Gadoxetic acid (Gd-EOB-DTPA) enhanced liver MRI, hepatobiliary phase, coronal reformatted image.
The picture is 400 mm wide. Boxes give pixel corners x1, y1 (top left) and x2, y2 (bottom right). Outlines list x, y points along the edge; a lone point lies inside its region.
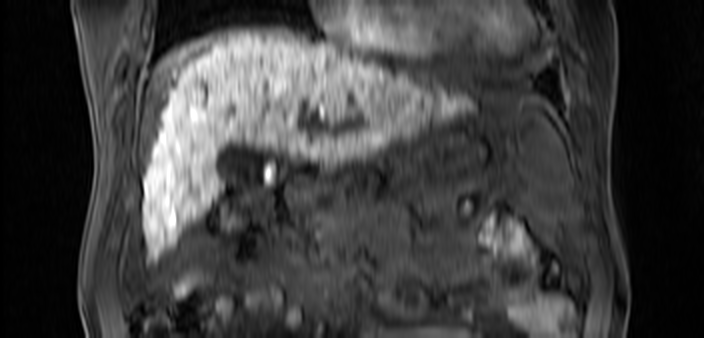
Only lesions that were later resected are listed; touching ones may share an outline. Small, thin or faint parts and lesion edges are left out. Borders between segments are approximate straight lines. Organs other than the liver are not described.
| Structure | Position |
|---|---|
| segment II (left lateral section, superior) | (352, 94) |
| segment III (left lateral section, inferior) | (332, 145) |
| segment IV (left medial section) | (273, 87) |
| segment V (right anterior section, inferior) | (178, 187) |
| segment VIII (right anterior section, superior) | (187, 121) |
This slice passes through no resected lesion.